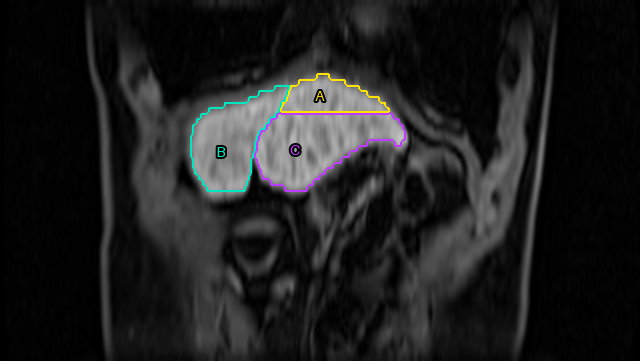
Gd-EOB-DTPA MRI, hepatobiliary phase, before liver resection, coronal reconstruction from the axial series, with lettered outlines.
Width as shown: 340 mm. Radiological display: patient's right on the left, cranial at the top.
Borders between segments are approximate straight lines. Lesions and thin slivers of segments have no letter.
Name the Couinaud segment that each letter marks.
A: segment II (left lateral section, superior)
B: segment IV (left medial section)
C: segment III (left lateral section, inferior)